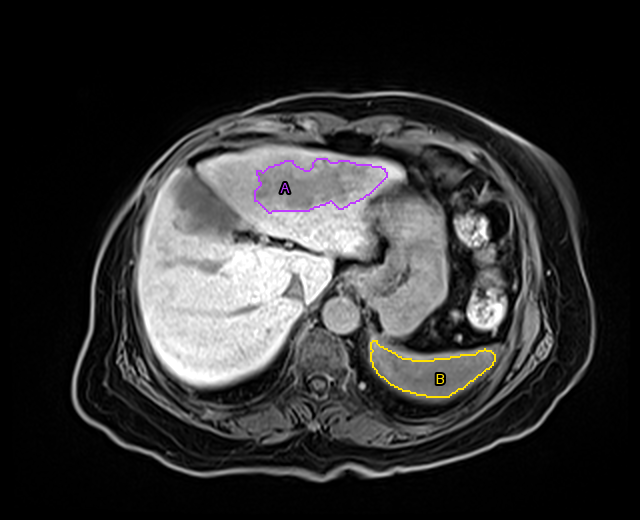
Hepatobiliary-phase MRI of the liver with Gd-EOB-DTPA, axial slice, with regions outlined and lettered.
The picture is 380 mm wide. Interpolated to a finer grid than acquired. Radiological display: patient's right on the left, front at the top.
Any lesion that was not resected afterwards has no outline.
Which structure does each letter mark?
A: liver lesion (later resected)
B: spleen